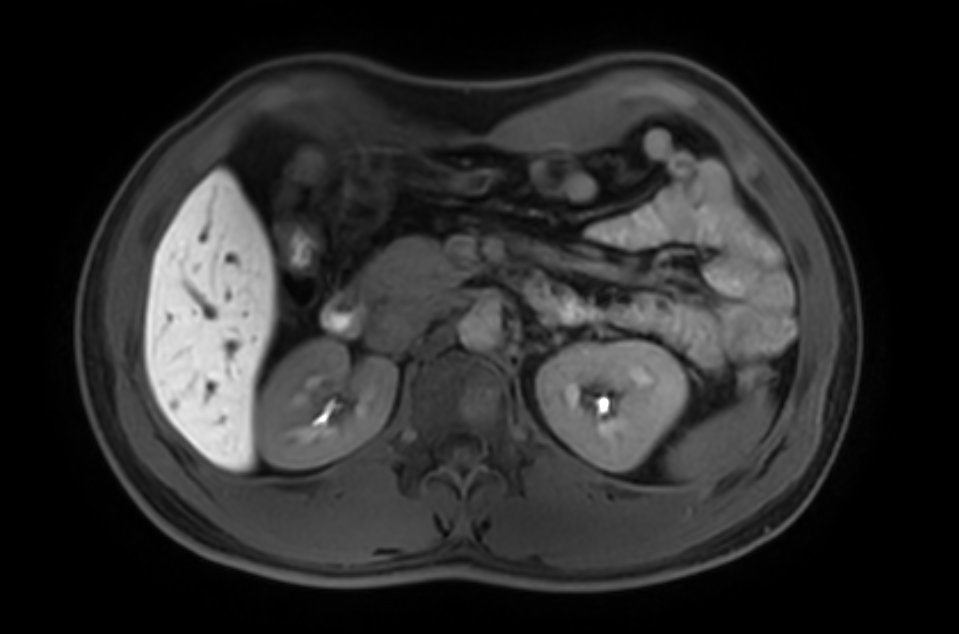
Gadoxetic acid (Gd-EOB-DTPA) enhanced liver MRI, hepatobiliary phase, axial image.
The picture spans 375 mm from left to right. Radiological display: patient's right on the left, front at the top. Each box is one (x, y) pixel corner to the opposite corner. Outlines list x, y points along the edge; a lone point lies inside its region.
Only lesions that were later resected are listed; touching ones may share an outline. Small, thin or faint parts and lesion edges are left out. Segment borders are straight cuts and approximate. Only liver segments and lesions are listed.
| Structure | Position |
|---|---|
| Couinaud segment V | outline 215,171 232,175 271,253 273,318 262,357 257,366 146,364 146,308 155,253 189,194 |
| Couinaud segment VI | outline 146,365 257,367 250,465 221,467 196,449 164,414 |